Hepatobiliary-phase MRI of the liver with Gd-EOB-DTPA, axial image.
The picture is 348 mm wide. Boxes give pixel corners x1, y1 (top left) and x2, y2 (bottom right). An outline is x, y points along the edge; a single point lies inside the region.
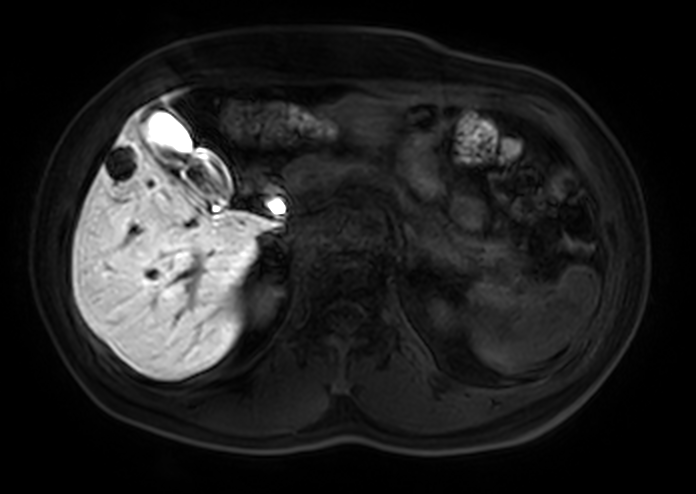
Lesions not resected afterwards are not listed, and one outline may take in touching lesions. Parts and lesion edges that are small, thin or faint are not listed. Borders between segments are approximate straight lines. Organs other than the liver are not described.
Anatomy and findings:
- Segment 5: outline 136,112 141,112 139,141 145,155 202,210 212,216 239,210 279,227 266,231 253,245 74,295 74,222 82,211 88,188 102,169 108,148 120,135 124,122
- Segment 6: outline 254,244 253,259 241,276 237,292 243,306 239,341 229,353 189,379 166,381 134,371 112,344 88,325 74,299 76,294
- Liver lesion: outline 118,144 131,144 143,156 141,173 127,183 114,183 104,173 104,158; located in segment 5; longest diameter 21 mm here; darker than the surrounding parenchyma